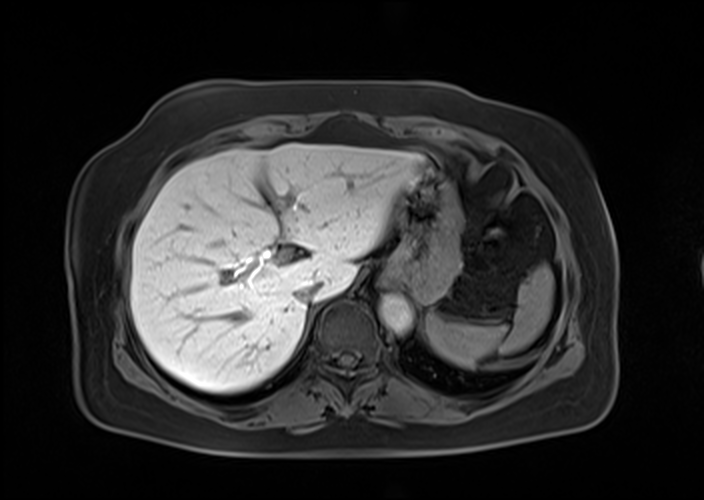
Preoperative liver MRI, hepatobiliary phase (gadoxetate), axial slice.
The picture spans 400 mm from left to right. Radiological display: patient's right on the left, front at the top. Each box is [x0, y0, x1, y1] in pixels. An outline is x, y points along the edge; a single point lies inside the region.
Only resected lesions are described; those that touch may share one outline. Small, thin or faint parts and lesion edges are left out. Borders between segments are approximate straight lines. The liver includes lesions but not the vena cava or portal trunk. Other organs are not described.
On this slice:
- Liver: [132, 144, 425, 391]
- Spleen: outline 540,268 553,272 553,303 547,325 529,345 521,351 476,357 473,369 434,349 426,329 430,314 462,326 505,324 507,331 501,336 505,342 514,329 518,290
This slice passes through no resected lesion.